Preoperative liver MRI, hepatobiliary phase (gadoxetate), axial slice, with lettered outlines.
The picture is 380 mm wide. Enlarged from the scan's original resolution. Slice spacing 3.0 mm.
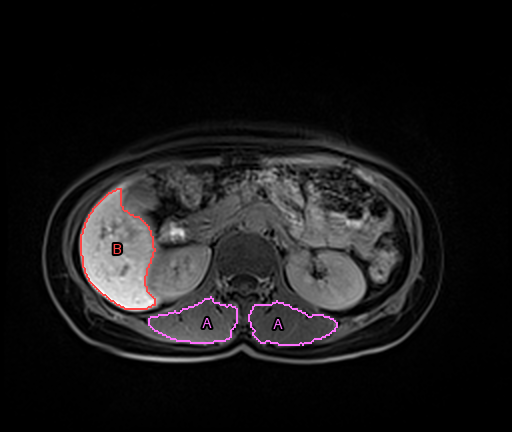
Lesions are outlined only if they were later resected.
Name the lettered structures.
A: paraspinal muscle group
B: liver